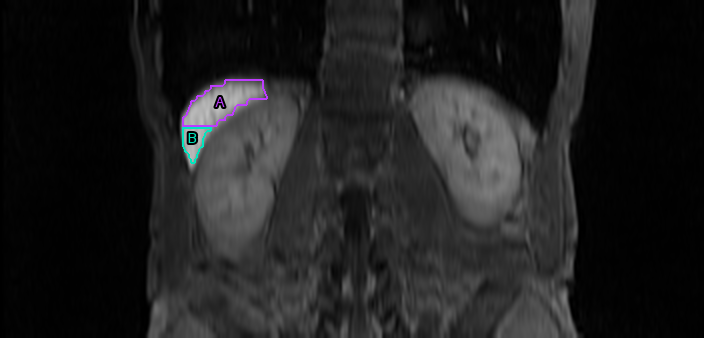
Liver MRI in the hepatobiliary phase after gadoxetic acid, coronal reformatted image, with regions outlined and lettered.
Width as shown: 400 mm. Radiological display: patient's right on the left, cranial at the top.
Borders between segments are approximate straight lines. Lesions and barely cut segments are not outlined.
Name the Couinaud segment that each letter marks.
A: segment VII
B: segment VI